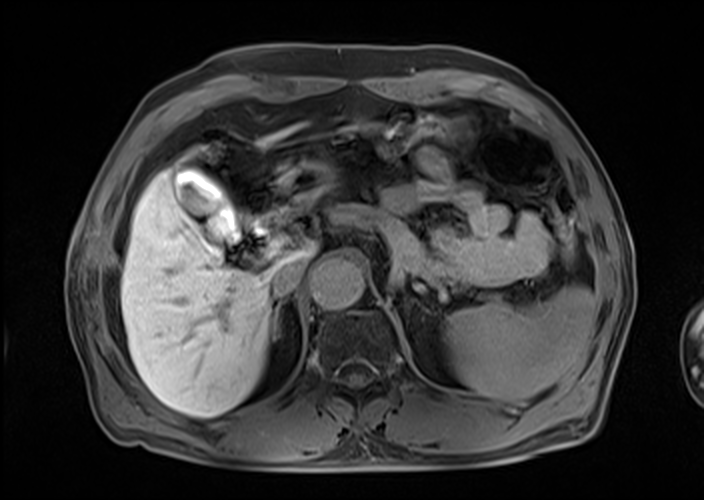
Preoperative liver MRI, hepatobiliary phase (gadoxetate), transverse slice.
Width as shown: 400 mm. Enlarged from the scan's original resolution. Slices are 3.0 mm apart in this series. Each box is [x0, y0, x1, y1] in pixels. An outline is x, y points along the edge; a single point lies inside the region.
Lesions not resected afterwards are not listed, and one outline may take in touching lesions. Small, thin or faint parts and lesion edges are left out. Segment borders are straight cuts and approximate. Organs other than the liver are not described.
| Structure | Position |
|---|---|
| segment V | outline 166,168 171,168 169,183 177,205 199,228 203,239 219,250 221,265 258,278 267,276 267,293 126,325 122,311 122,276 134,214 156,174 |
| segment VI | outline 260,294 267,294 269,306 265,355 257,381 239,403 215,415 192,415 170,407 154,395 132,359 126,326 |
This slice passes through no resected lesion.